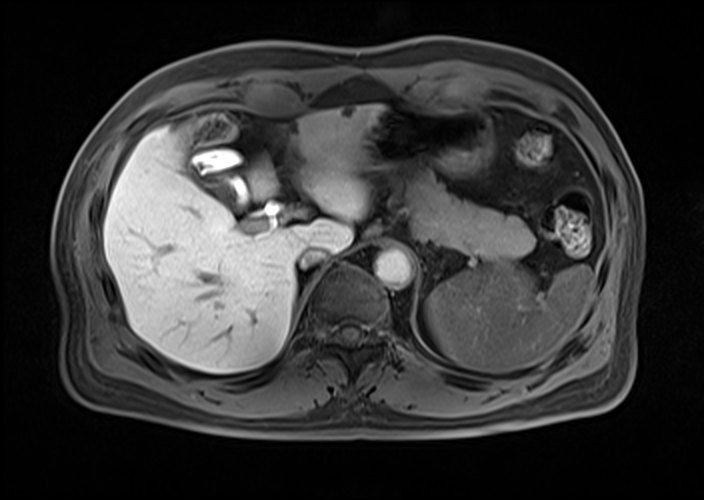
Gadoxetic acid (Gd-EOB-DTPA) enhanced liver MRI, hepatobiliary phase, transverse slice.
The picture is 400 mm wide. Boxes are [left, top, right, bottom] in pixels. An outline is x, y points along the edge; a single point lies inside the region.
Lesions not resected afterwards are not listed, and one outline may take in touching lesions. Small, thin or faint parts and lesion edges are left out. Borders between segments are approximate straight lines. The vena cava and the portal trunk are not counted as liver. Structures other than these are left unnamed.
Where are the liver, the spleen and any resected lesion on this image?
The liver lies at outline 356,104 383,104 355,162 369,190 367,215 347,222 353,241 341,253 308,249 297,256 297,297 281,349 251,369 206,373 138,337 104,255 104,220 140,140 169,124 181,171 219,200 246,236 318,218 341,222 302,193 306,158 298,118 and outline 262,156 271,158 275,170 275,179 277,180 277,193 265,201 256,201 250,195 246,172. The spleen occupies outline 578,268 587,268 589,279 575,319 543,355 527,363 486,367 454,357 434,327 434,298 462,278 507,272 523,284 537,308 564,274.